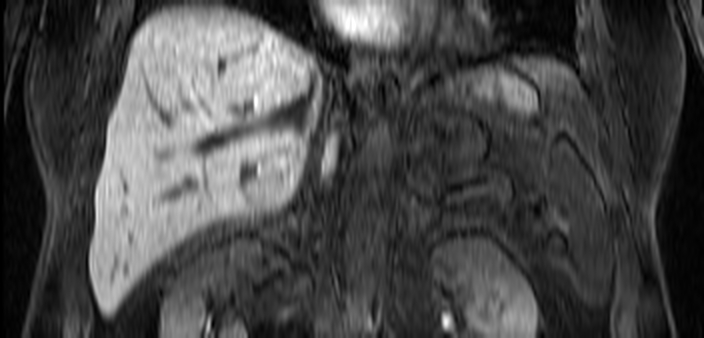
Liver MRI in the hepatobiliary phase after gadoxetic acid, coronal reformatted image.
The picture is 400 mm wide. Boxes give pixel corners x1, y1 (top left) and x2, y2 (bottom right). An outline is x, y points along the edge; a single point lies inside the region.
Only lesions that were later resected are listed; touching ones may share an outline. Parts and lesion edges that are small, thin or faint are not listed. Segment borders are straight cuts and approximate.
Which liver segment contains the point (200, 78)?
Segment 8.
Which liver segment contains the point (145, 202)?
Segment 5.
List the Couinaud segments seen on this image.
Segments 1, 2, 5, 7 and 8.